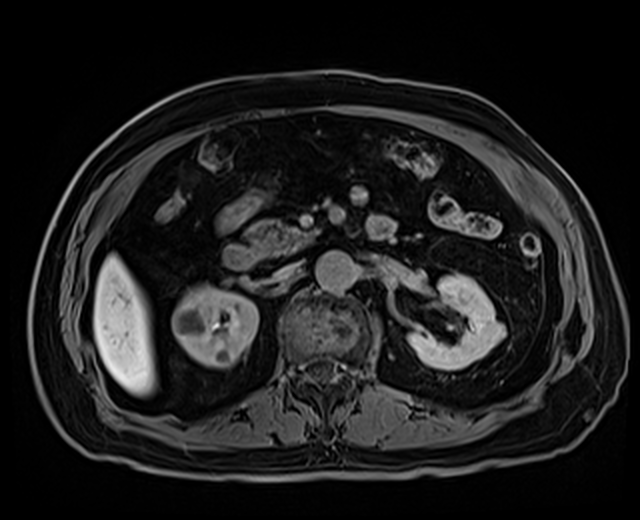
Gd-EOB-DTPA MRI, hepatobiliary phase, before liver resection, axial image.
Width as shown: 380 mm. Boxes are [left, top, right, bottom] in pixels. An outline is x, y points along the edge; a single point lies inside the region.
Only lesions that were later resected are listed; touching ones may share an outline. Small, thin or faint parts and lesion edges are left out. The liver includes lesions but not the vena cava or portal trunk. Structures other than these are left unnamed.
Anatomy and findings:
- Liver: [96, 252, 157, 395]
- Right paraspinal muscle group: [186, 400, 319, 447]
- Left paraspinal muscle group: [332, 386, 469, 449]
No lesion that was later resected is cut by this slice.